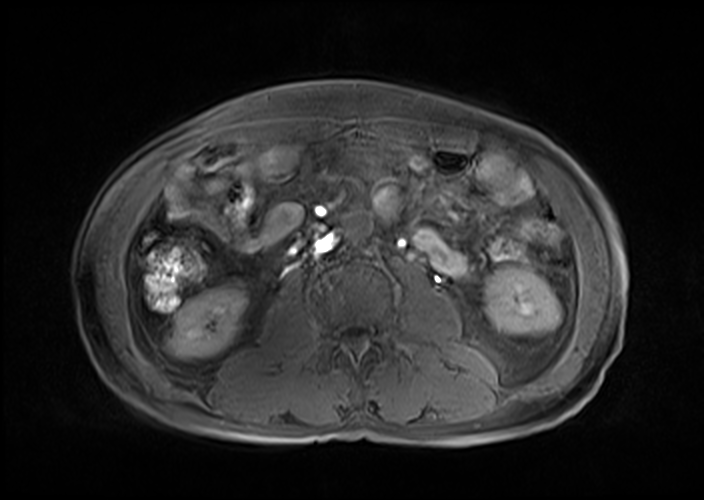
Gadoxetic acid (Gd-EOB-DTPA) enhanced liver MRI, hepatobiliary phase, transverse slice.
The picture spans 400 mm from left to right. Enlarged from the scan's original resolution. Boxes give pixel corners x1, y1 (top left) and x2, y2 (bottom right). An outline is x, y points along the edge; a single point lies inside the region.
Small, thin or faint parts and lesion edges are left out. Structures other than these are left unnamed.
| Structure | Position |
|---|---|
| right paraspinal muscle group (erector spinae) | (311, 399) |
| left paraspinal muscle group (erector spinae) | outline 396,358 412,370 435,364 444,376 473,382 489,396 491,407 473,419 444,419 431,407 424,407 403,421 388,421 378,413 376,398 370,395 370,376 |